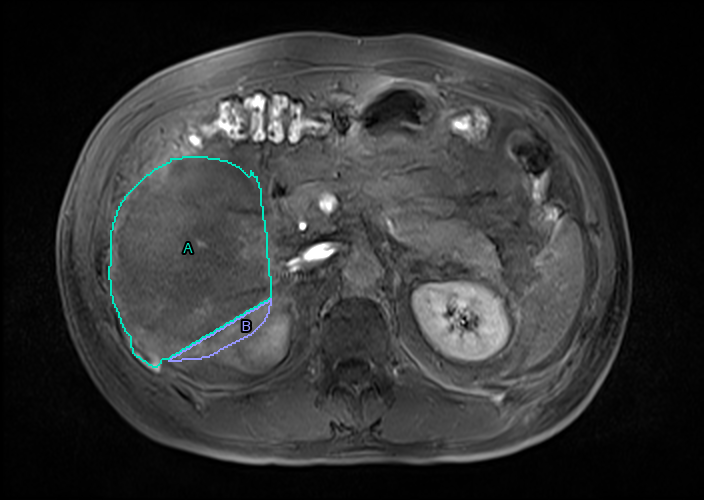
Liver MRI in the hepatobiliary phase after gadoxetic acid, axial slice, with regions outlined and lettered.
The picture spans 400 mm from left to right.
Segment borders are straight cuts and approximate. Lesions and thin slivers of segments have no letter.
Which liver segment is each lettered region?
A: segment 5
B: segment 6